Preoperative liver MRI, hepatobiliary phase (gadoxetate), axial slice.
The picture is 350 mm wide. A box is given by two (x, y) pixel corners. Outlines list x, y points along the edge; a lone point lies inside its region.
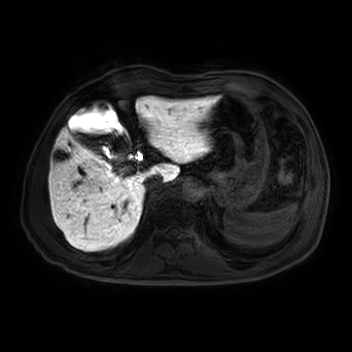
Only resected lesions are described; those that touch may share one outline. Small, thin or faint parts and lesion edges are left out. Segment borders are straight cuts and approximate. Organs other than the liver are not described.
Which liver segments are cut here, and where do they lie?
Segment I lies at (168, 171). Segment III: (174, 126). Segment V lies at (73, 171). Segment VI lies at (94, 221). The liver lesion occupies (52, 148)-(71, 166), located in segment V, measuring 21 mm on this slice, hypointense to the surrounding liver.